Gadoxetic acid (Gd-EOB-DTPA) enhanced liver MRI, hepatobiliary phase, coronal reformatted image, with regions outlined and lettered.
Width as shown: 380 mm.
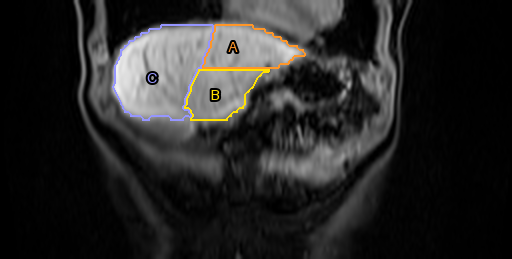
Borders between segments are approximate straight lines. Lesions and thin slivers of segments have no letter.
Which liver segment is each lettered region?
A: Couinaud segment II
B: Couinaud segment III
C: Couinaud segment IV